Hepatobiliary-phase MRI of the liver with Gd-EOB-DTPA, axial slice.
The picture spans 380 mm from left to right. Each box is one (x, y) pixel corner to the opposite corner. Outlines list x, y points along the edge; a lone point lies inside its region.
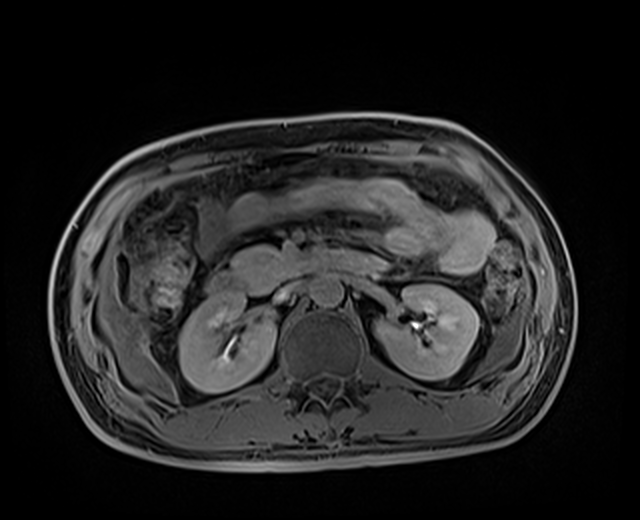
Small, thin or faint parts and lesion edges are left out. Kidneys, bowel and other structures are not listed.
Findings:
- Right paraspinal muscle group (erector spinae): (164, 400) to (323, 449)
- Left paraspinal muscle group (erector spinae): (336, 390) to (501, 439)